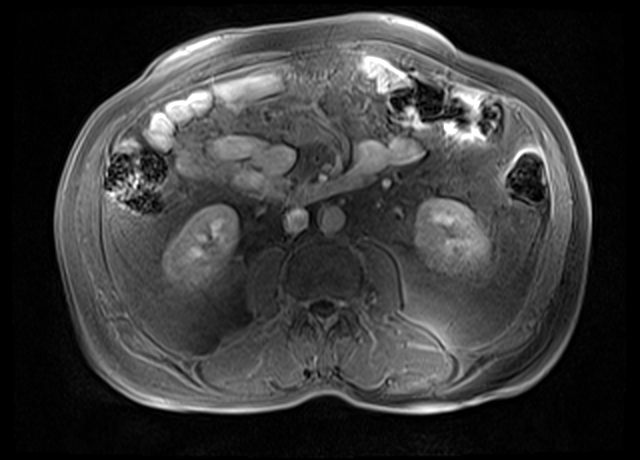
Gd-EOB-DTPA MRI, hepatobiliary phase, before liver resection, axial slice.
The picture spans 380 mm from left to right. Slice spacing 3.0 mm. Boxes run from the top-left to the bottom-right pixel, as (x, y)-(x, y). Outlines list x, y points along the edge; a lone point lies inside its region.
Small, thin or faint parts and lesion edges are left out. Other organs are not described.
{"right back muscle group (paraspinal)": "outline (276, 330) (286, 340) (301, 336) (309, 338) (315, 346) (311, 365) (303, 370) (303, 381) (299, 385) (280, 389) (264, 381) (263, 397) (228, 397) (210, 391) (192, 375) (194, 362) (239, 352) (254, 340)", "left back muscle group (paraspinal)": "outline (372, 322) (393, 330) (404, 344) (441, 352) (453, 364) (451, 377) (441, 385) (411, 393) (378, 393) (375, 389) (362, 389) (344, 381) (334, 361) (334, 344) (340, 336) (357, 340) (358, 332) (369, 332)"}